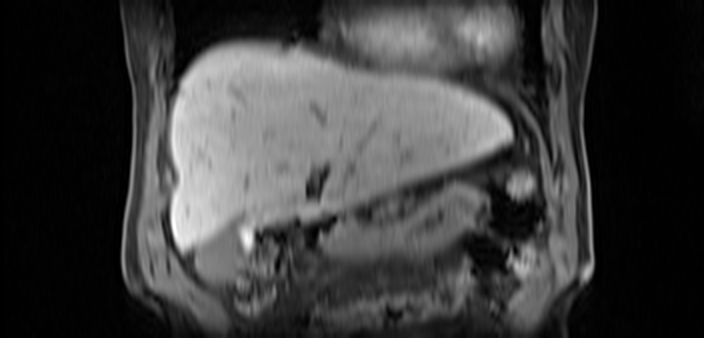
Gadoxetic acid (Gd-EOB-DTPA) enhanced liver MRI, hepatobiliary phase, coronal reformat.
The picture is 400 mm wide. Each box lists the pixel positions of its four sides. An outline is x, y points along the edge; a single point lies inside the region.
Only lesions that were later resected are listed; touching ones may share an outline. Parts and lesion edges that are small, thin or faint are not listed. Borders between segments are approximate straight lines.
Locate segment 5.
Outline (175, 153) (237, 153) (234, 163) (217, 170) (217, 230) (212, 237) (195, 242) (192, 247) (178, 246) (172, 225) (172, 202) (178, 188).
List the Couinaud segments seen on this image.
Segments 2, 3, 4, 5 and 8.
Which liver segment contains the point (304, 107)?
Segment 4.